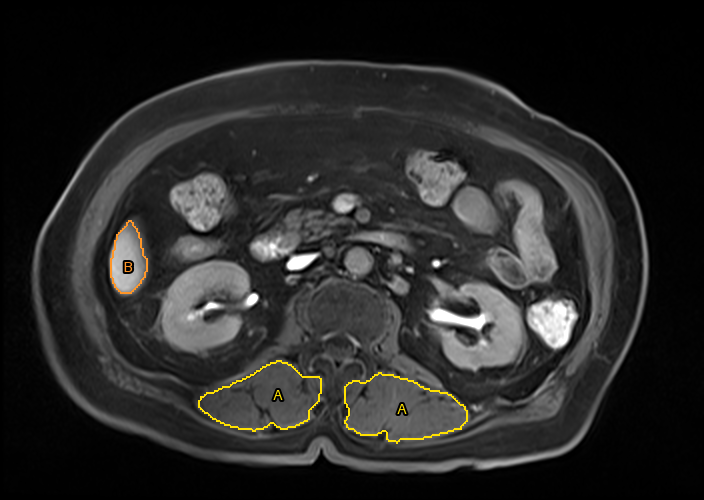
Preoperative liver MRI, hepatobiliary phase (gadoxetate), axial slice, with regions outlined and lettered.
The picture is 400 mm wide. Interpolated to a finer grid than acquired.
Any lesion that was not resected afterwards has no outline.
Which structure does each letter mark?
A: paraspinal musculature
B: liver